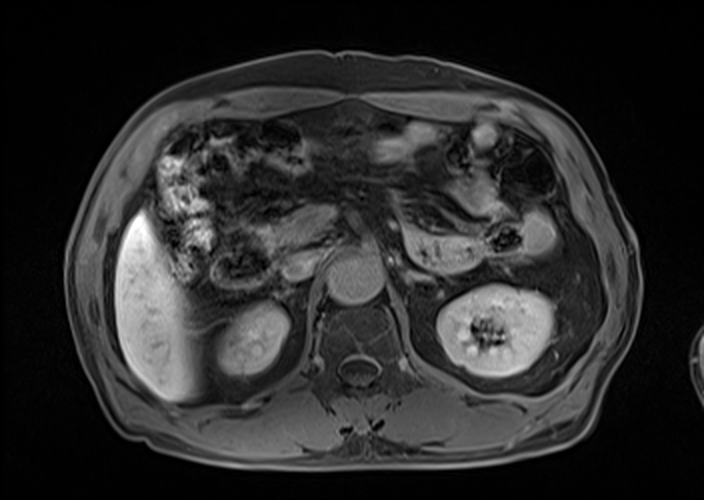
Preoperative liver MRI, hepatobiliary phase (gadoxetate), transverse slice.
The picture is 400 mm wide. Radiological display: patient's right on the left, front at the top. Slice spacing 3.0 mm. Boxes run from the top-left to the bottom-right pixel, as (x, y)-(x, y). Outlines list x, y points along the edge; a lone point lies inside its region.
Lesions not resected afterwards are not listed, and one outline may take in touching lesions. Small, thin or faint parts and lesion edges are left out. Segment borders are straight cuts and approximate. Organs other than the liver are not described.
S5 lies at outline (138, 216) (145, 218) (161, 261) (173, 280) (181, 313) (118, 327) (114, 295) (116, 266) (124, 238). S6: outline (174, 314) (181, 314) (187, 330) (193, 389) (181, 399) (166, 399) (148, 387) (130, 367) (120, 345) (118, 328).